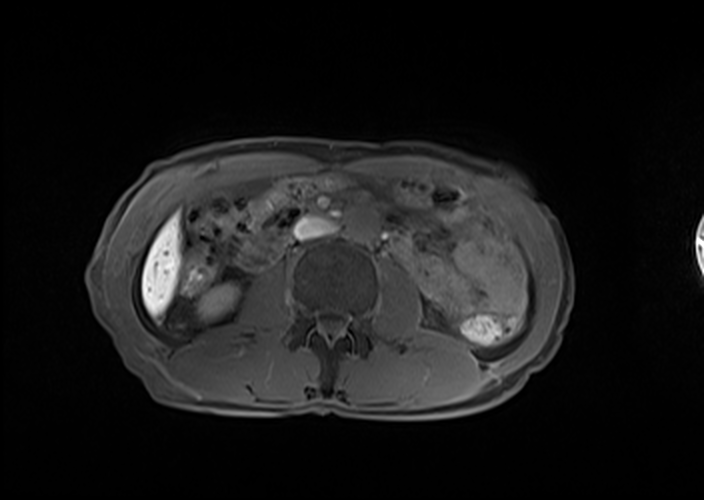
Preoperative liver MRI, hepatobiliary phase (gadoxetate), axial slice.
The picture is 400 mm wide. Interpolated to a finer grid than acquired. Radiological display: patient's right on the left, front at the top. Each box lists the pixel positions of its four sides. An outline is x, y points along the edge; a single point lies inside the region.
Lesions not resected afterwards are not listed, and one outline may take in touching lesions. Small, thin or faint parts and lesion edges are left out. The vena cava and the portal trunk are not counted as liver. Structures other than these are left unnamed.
{"liver": "left=142, top=208, right=181, bottom=315", "right paraspinal musculature": "left=180, top=338, right=321, bottom=401", "left paraspinal musculature": "left=336, top=346, right=479, bottom=405"}